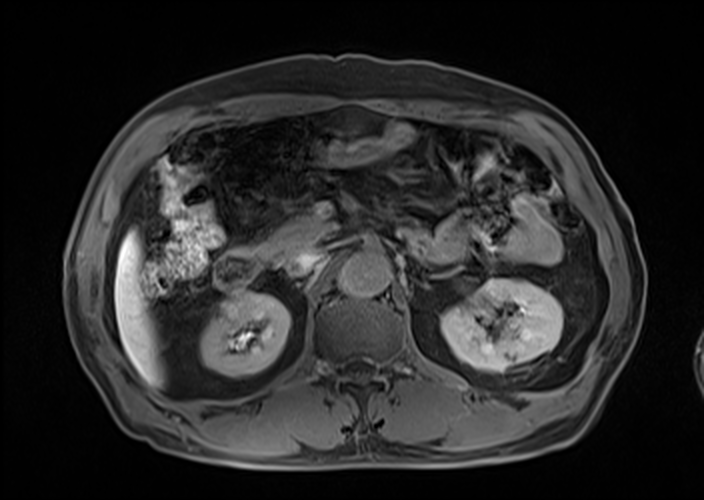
Hepatobiliary-phase MRI of the liver with Gd-EOB-DTPA, axial slice.
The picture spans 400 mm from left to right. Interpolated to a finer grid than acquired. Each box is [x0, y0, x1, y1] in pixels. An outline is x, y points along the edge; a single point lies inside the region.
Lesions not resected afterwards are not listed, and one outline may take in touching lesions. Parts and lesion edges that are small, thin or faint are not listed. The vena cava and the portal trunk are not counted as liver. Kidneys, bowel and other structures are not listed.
The liver occupies outline 128,236 133,238 137,246 135,281 139,290 139,301 153,336 155,361 159,368 157,383 150,383 130,359 116,317 116,268 122,244. The right paraspinal muscle group is seen at outline 294,390 317,390 332,400 351,398 357,406 357,417 353,425 339,428 345,439 327,449 312,449 302,441 291,455 226,453 202,443 204,422 228,414 257,416 264,404. The left paraspinal muscle group occupies outline 400,384 441,388 470,402 499,402 523,412 525,423 509,439 457,449 438,449 446,445 443,439 424,439 413,445 388,441 382,437 384,422 370,419 370,404 374,394 395,396.